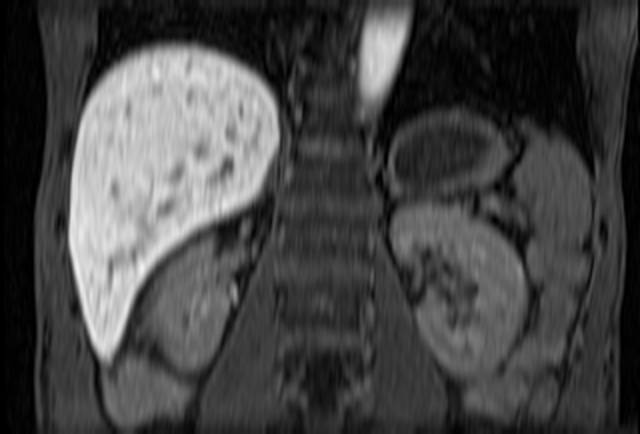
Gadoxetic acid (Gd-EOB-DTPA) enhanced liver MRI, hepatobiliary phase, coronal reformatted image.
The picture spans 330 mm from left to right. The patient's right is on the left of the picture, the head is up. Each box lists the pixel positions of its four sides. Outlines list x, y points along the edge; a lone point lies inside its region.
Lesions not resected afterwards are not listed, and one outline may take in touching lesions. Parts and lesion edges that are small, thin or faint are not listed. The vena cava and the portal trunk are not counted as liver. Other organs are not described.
The liver is seen at left=66, top=41, right=279, bottom=365. The spleen is seen at left=518, top=136, right=589, bottom=250.
This slice passes through no resected lesion.